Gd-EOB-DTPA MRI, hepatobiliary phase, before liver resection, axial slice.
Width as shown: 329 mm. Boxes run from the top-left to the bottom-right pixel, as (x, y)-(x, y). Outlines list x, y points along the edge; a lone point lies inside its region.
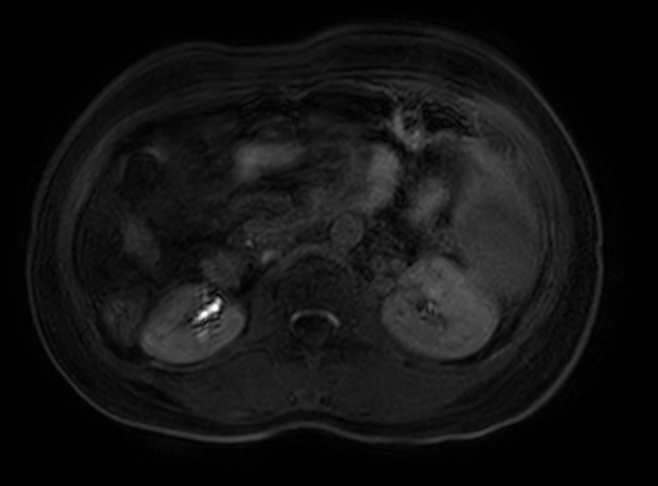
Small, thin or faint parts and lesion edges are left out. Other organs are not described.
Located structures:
- Spleen: (456, 150)-(535, 299)